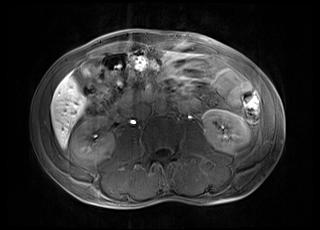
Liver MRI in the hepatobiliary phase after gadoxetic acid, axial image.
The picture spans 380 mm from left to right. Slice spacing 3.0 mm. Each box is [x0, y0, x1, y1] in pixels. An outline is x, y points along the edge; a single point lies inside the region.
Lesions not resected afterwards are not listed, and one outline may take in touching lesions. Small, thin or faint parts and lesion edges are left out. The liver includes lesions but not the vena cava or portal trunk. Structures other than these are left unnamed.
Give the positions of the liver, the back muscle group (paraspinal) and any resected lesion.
The liver occupies [51, 76, 84, 147]. The right back muscle group (paraspinal) occupies [100, 169, 157, 199]. Left back muscle group (paraspinal): [172, 163, 229, 195].
No lesion that was later resected is cut by this slice.